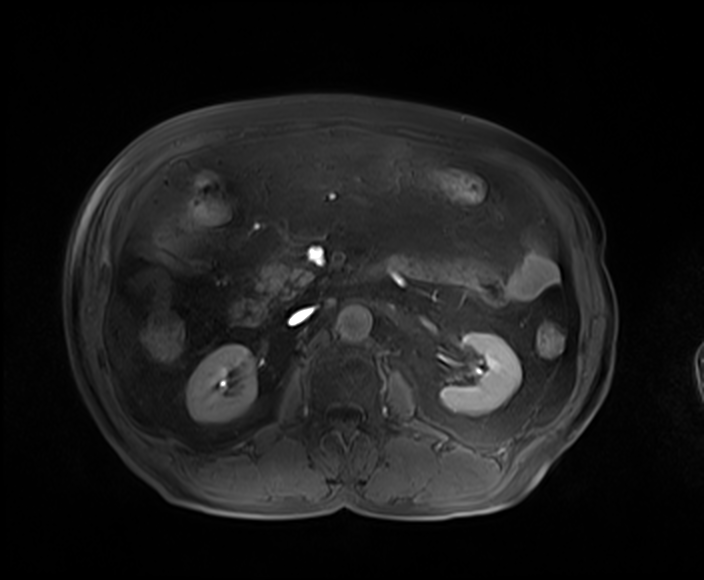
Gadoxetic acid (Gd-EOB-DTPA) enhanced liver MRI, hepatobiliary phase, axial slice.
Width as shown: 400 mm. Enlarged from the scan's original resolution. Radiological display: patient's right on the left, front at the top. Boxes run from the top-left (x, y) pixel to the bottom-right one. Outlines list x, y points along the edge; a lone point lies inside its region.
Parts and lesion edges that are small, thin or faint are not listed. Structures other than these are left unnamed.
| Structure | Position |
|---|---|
| right back muscle group (paraspinal) | outline 282,442 301,444 312,468 324,452 339,460 339,473 329,480 325,497 319,501 307,497 301,501 297,497 242,499 212,491 196,479 214,460 249,458 257,464 |
| left back muscle group (paraspinal) | outline 396,436 427,442 436,454 469,448 493,458 501,477 479,495 451,501 418,503 411,497 374,501 368,497 368,484 356,473 358,454 375,450 383,466 386,446 |